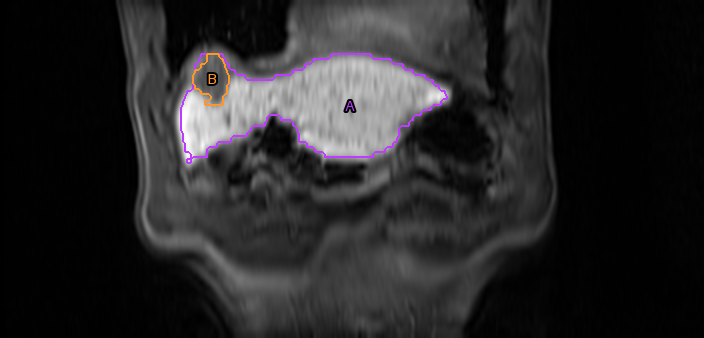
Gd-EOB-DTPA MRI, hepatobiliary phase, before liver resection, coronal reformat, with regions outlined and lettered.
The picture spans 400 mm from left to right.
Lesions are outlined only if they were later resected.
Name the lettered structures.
A: liver
B: hepatic lesion (later resected)